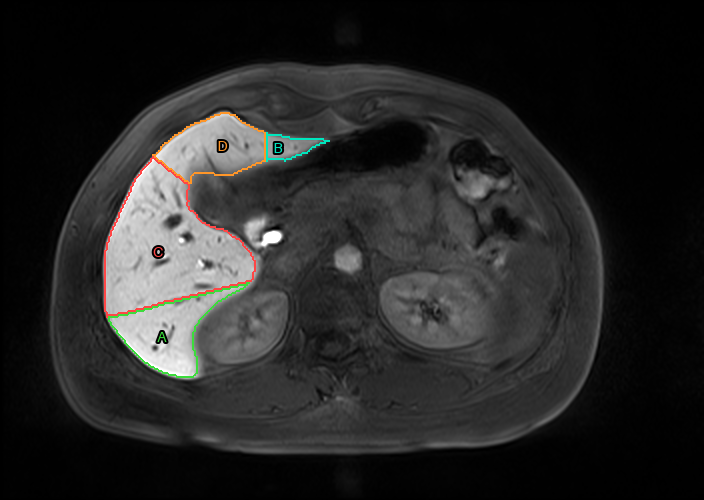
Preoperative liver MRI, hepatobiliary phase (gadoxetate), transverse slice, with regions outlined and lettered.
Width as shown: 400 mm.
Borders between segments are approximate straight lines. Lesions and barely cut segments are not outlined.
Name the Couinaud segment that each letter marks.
A: segment VI
B: segment III
C: segment V
D: segment IV